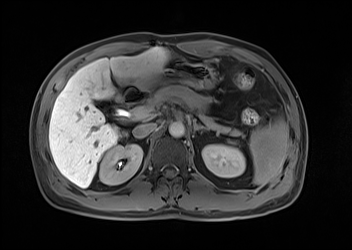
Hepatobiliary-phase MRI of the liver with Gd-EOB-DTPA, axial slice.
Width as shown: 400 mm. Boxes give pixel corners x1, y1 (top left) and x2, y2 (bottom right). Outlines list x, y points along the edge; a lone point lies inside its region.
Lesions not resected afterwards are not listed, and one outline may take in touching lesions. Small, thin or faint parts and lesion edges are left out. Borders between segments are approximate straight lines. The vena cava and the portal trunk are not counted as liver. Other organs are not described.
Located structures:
- Liver: outline 155,46 169,51 167,61 159,71 122,81 115,77 111,68 111,81 118,91 112,97 93,100 93,106 115,131 116,144 101,155 89,185 80,187 60,172 50,150 50,120 57,97 72,75 86,65 102,58 136,56
- Spleen: x1=250 y1=120 x2=284 y2=181
- Right back muscle group (paraspinal): x1=97 y1=183 x2=167 y2=209
- Left back muscle group (paraspinal): x1=173 y1=182 x2=249 y2=208